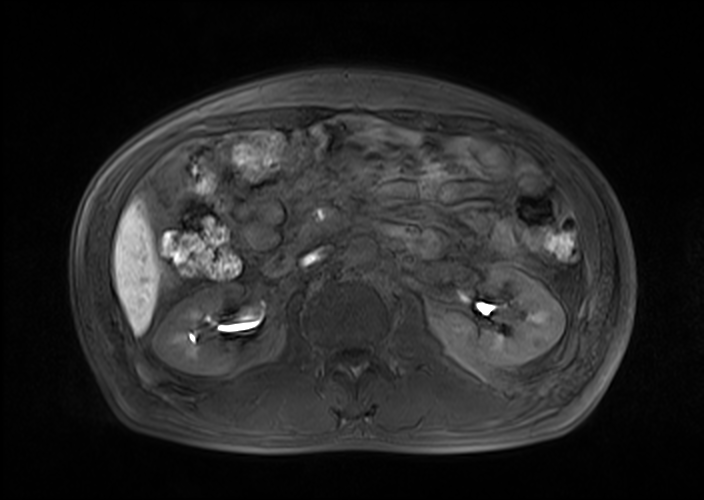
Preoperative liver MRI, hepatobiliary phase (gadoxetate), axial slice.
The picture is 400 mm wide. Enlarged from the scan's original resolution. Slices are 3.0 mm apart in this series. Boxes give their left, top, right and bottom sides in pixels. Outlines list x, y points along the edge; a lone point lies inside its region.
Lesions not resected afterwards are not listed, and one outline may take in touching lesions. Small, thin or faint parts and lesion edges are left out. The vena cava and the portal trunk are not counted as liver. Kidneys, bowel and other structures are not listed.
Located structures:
- Liver: outline (132, 206) (137, 208) (147, 226) (157, 266) (153, 309) (145, 329) (139, 333) (130, 323) (116, 281) (116, 240) (120, 222)
- Right back muscle group (paraspinal): (292, 408)
- Left back muscle group (paraspinal): (425, 402)
This slice passes through no resected lesion.